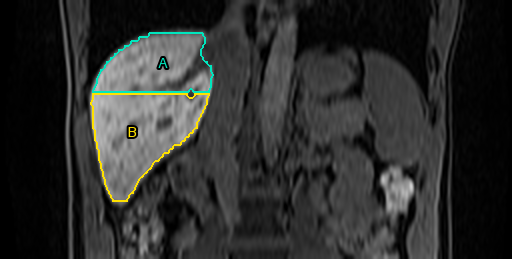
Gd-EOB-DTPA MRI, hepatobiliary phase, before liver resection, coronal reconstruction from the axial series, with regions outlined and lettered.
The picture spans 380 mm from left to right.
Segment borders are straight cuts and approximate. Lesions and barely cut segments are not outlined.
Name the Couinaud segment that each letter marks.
A: segment 7
B: segment 6